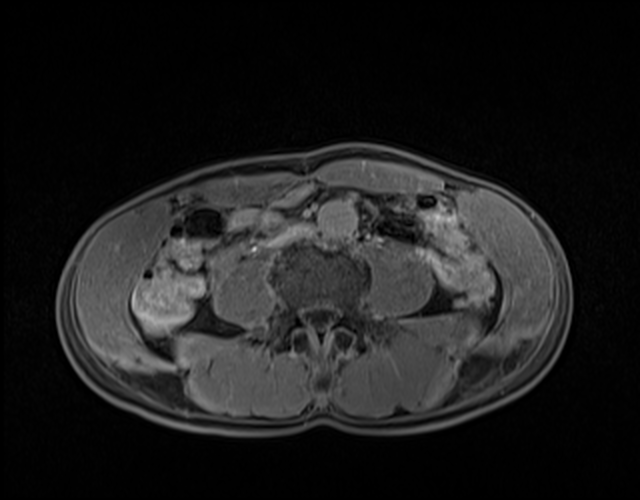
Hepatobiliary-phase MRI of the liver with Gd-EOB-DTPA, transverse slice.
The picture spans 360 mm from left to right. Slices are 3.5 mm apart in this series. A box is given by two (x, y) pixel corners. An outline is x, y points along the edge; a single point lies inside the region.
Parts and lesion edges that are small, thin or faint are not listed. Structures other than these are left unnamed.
The right paraspinal muscle group occupies outline (234, 348) (257, 348) (267, 356) (268, 362) (282, 354) (297, 354) (307, 364) (309, 403) (291, 417) (270, 417) (263, 413) (232, 415) (210, 411) (200, 405) (190, 397) (186, 385) (190, 370) (200, 358) (213, 360). The left paraspinal muscle group occupies outline (402, 338) (417, 338) (435, 346) (444, 358) (457, 358) (451, 387) (435, 403) (417, 409) (408, 409) (400, 403) (387, 415) (354, 415) (344, 411) (334, 401) (334, 386) (342, 379) (342, 374) (368, 352) (395, 348) (396, 340).